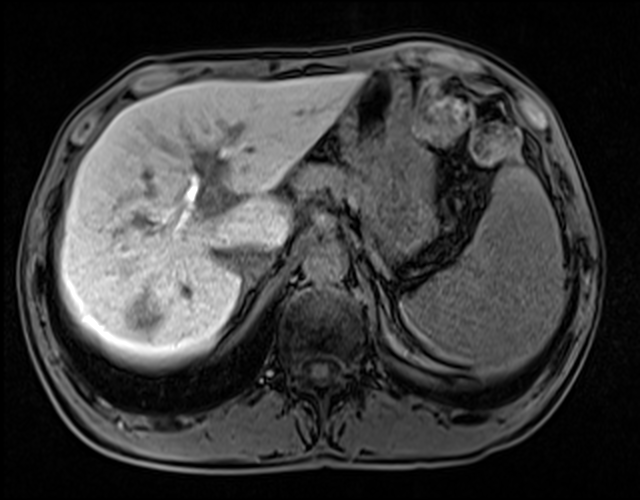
Hepatobiliary-phase MRI of the liver with Gd-EOB-DTPA, transverse slice.
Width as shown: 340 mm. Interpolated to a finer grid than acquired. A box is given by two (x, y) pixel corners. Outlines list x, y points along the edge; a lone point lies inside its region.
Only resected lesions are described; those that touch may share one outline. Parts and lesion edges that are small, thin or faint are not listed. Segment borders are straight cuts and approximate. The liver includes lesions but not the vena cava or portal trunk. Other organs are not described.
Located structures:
- Liver: (62, 70)-(371, 359)
- Spleen: (402, 168)-(561, 361)
- Lesion: (124, 286)-(167, 337); lying in segment VII; longest diameter 28 mm here; hypointense relative to the liver